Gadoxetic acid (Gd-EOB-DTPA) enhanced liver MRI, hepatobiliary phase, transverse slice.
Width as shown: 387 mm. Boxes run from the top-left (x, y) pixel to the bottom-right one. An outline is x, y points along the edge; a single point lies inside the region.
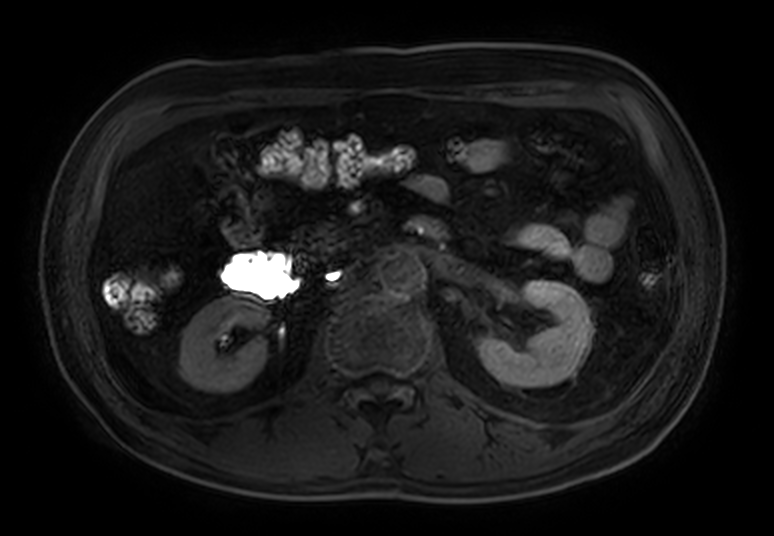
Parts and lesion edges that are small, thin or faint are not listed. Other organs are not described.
The right paraspinal muscle group (erector spinae) occupies outline 310,392 341,406 344,416 369,424 369,441 357,454 355,473 347,477 250,473 220,463 210,453 210,444 220,434 267,420. Left paraspinal muscle group (erector spinae): outline 422,384 449,390 447,395 454,402 486,420 513,424 543,438 549,444 549,459 529,469 483,477 410,473 388,439 388,424 398,414 414,413 414,408 422,403.